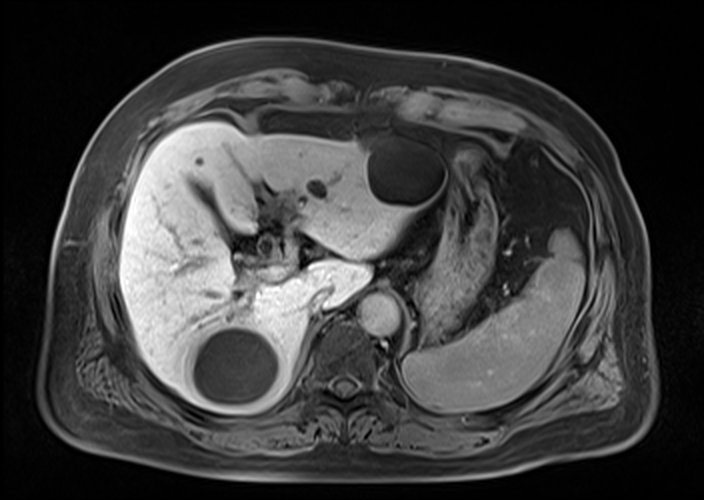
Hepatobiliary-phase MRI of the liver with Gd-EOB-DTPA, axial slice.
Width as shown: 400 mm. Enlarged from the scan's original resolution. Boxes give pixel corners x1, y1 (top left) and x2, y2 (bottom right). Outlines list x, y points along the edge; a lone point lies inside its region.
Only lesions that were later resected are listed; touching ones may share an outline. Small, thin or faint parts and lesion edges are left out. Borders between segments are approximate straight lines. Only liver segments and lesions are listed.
Segment I (caudate lobe) lies at (341, 279). Segment II (left lateral section, superior) lies at (357, 196). Segment IV (left medial section) is seen at (212, 151). Segment VII (right posterior section, superior) is seen at (239, 364). Segment VIII (right anterior section, superior) lies at (175, 266). The liver lesion occupies x1=362 y1=130 x2=445 y2=207, located in segment II, measuring 53 mm on this slice, hypointense relative to the liver.